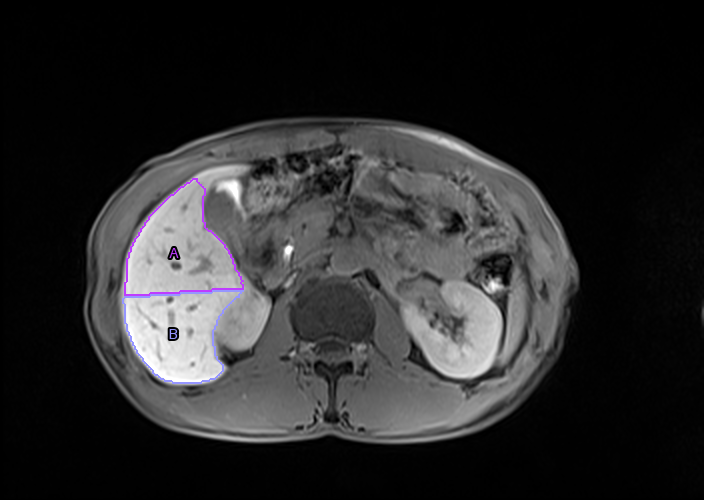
Preoperative liver MRI, hepatobiliary phase (gadoxetate), transverse slice, with regions outlined and lettered.
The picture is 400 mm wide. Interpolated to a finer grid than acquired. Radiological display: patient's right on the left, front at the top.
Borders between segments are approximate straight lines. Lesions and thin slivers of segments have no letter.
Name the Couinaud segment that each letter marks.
A: segment V
B: segment VI